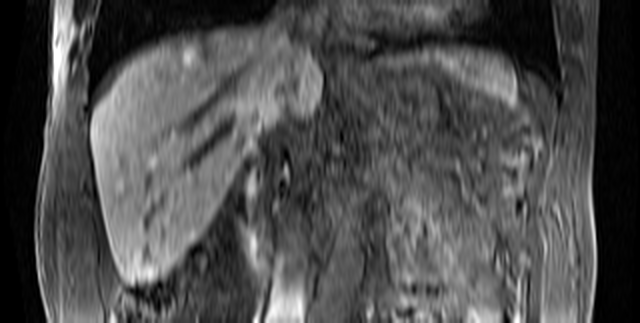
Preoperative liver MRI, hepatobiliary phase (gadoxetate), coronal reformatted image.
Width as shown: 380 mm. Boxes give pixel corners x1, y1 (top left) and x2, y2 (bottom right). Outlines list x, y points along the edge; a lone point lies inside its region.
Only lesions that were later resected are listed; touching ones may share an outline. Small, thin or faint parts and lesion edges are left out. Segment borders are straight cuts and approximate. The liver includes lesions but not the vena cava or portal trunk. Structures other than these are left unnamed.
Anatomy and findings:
- Liver: outline 267,25 281,31 290,55 308,50 317,61 321,99 310,115 269,105 259,122 259,145 239,152 203,230 166,272 148,282 127,282 114,261 96,180 90,134 96,107 139,50 161,40 179,40 185,30 214,35 217,30 264,30 and outline 377,50 488,50 491,56 507,56 503,64 513,66 515,99 509,100 506,95 499,95 486,85 477,85 474,80 457,80 455,70 443,70 433,60 424,60 422,65 391,65 389,60 376,54
- Lesion: outline 185,30 211,31 207,36 207,44 215,46 215,54 210,55 208,60 202,60 196,70 183,70 178,59 178,41 186,39; in S7; measuring 29 mm on this slice